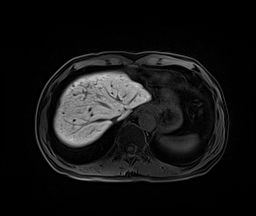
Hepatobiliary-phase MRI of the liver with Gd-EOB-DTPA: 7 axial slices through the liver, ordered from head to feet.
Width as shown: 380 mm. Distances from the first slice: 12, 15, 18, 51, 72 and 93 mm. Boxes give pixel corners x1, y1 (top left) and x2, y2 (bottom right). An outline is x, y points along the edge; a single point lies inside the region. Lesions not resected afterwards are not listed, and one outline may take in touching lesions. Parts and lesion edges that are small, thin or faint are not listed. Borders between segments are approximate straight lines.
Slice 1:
Cuts segments I, II, IV, VII and VIII.
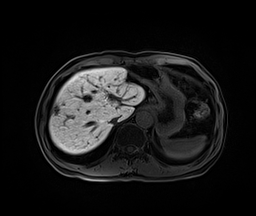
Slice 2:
Cuts segments I, II, IV, VII and VIII. Lesion 1 at x1=52 y1=104 x2=60 y2=116, lying in segment VIII, 20 mm across on this slice, darker than the surrounding parenchyma. Lesion 2 at x1=83 y1=94 x2=92 y2=102, located in segments IV and VIII, measuring 15 mm on this slice, hypointense to the surrounding liver.
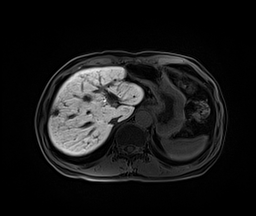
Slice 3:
Cuts segments I, III, IV, VII and VIII. Lesion 1 at x1=51 y1=108 x2=59 y2=117, lying in segment VIII, longest diameter 16 mm here, hypointense relative to the liver. Lesion 2 at x1=83 y1=93 x2=92 y2=102, located in segments IV and VIII, longest diameter 16 mm here, darker than the surrounding parenchyma.
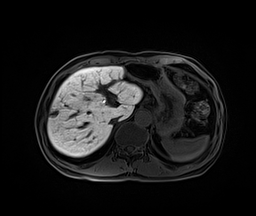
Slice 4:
Cuts segments I, III, IV, VII and VIII. Lesion 1 at x1=49 y1=108 x2=59 y2=118, located in segment VIII, 19 mm across on this slice, hypointense relative to the liver. Lesion 2 at x1=83 y1=95 x2=90 y2=100, lying in segment VIII, partly also segment IV, 12 mm across on this slice, darker than the surrounding parenchyma.
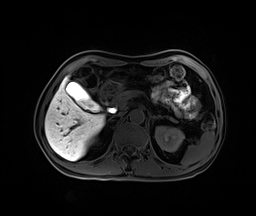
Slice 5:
Cuts segments V and VI.
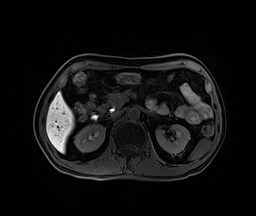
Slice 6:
Cuts the liver.
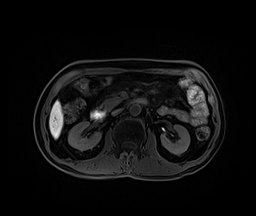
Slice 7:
Cuts the liver.
Impression: lesion 1 in segment VIII, up to 20 mm across; lesion 2 in segments IV and VIII, up to 16 mm across; later resected. Pathology after resection: hepatic metastasis. Pathology of the surrounding liver: hepatitis.